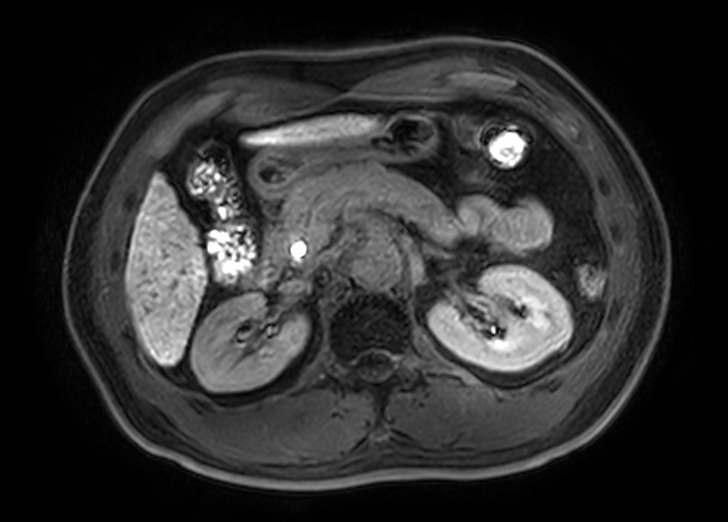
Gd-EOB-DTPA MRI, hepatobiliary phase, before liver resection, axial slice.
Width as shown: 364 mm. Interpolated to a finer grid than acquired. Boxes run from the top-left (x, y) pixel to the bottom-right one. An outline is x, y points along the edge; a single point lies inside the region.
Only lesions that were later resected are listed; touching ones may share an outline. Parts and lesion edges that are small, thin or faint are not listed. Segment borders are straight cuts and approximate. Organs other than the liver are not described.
Couinaud segment III occupies outline 330,116 361,116 371,120 371,127 355,135 307,143 252,143 248,139 260,132. Couinaud segment V: outline 154,176 165,180 177,207 193,226 203,256 203,273 126,279 132,234. Couinaud segment VI occupies outline 178,274 203,274 205,283 179,359 160,363 148,351 136,327 126,280.
This slice passes through no resected lesion.